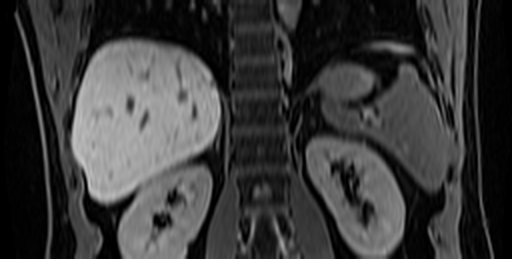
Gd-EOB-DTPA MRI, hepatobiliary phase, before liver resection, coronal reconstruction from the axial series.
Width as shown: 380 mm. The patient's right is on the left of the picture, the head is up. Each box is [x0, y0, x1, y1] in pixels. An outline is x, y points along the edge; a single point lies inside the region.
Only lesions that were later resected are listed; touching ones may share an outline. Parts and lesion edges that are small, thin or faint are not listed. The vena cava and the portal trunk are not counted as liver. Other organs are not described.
Anatomy and findings:
- Liver: outline 109,40 160,40 173,49 197,53 199,63 215,78 219,120 207,148 196,157 187,157 184,165 173,165 139,181 121,201 94,201 76,152 72,118 82,74 92,59 90,53 and outline 377,40 394,40 397,45 413,45 413,51 406,52 404,56 397,56 395,52 389,52 387,48 373,48 372,45
- Spleen: outline 402,61 413,65 419,83 437,102 439,124 447,130 441,134 445,152 439,193 424,189 389,145 371,133 338,128 322,108 325,97 356,113 363,105 377,105 398,79
No resected lesion lies on this slice.